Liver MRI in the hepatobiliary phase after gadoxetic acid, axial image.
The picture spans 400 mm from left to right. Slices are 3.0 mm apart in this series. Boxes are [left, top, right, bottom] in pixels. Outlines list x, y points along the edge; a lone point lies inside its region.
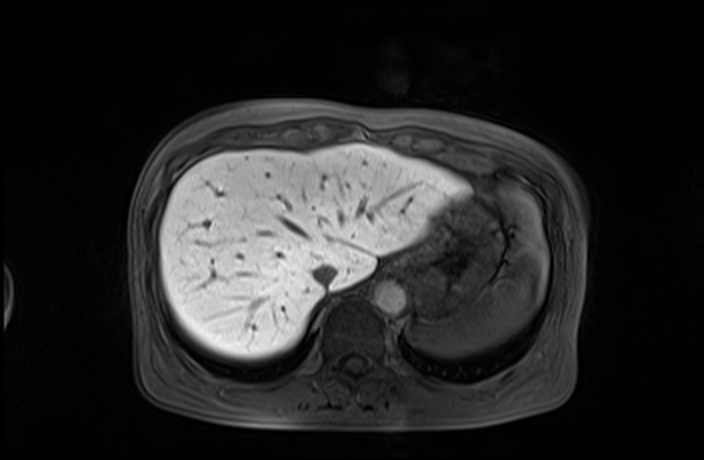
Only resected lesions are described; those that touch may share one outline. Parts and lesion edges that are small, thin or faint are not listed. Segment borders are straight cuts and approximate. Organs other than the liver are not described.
Segment I lies at outline 344,246 363,250 373,256 375,258 375,269 365,279 345,289 328,291 326,284 334,277 336,270 333,267 324,265 322,258 332,250. Segment II is seen at outline 346,144 369,144 439,166 465,180 471,186 471,193 440,207 433,214 431,227 415,245 377,257 351,245 340,247 320,152. Segment IV is seen at outline 232,152 319,152 339,247 326,255 218,159 220,154. Segment VII is seen at outline 164,276 313,276 321,286 321,295 307,312 301,335 287,351 253,363 242,363 208,353 184,333 166,297. Segment VIII lies at outline 210,156 215,156 325,254 313,275 164,275 160,259 160,224 164,210 178,180 194,164.
No lesion that was later resected is cut by this slice.